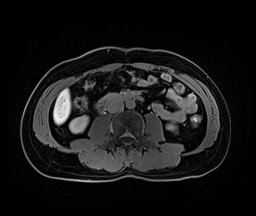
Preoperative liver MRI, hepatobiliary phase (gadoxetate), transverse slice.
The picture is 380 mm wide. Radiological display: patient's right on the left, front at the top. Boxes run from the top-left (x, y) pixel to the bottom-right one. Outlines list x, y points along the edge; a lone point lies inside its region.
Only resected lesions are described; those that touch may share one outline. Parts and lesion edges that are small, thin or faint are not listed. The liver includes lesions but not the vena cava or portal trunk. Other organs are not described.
The liver is seen at outline 64,90 67,90 68,92 69,111 64,121 61,123 57,123 54,119 55,104 57,98. The right paraspinal musculature lies at outline 85,149 102,149 112,155 118,149 124,153 125,160 122,163 121,167 114,172 109,172 103,167 101,169 96,169 89,167 78,158 79,152. Left paraspinal musculature: outline 148,149 155,149 159,153 162,151 175,154 179,157 179,163 175,166 139,171 133,167 131,160 128,158 128,154 131,150 136,151 141,157 143,153 146,152.